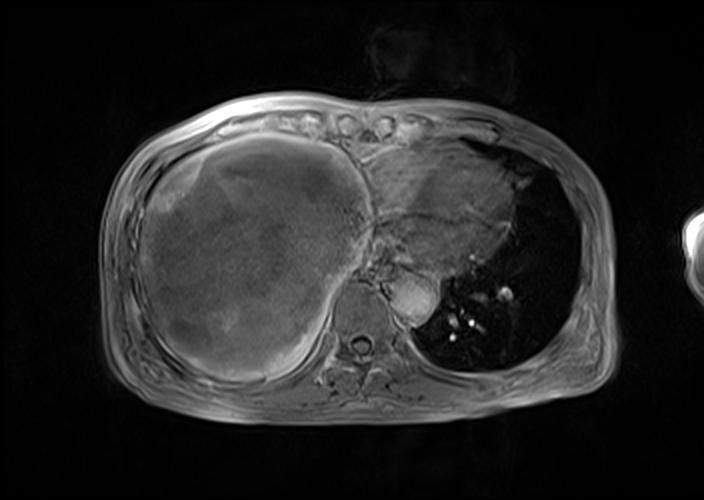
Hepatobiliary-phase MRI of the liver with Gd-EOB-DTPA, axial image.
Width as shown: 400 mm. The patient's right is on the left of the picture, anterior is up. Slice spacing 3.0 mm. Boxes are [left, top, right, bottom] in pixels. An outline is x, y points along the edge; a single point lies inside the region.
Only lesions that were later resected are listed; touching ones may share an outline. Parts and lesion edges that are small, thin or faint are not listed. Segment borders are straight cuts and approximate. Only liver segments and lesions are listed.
Findings:
- Couinaud segment IV: outline 266,132 295,134 331,144 345,152 365,180 371,200 371,231 363,247 324,205
- Couinaud segment VII: outline 322,290 331,290 327,309 307,347 285,371 259,379 220,379 194,367 172,347 154,311
- Couinaud segment VIII: outline 254,132 265,132 273,140 323,205 343,224 361,248 359,261 331,289 154,309 142,275 140,254 144,220 158,182 182,160 206,146
- Lesion: outline 240,140 285,140 310,148 325,144 349,160 367,200 351,265 325,292 309,331 297,347 247,371 184,349 148,275 148,228 162,188 202,154; located in Couinaud segment VIII, extending into Couinaud segments VII and IV; measuring 142 mm on this slice; darker than the surrounding parenchyma